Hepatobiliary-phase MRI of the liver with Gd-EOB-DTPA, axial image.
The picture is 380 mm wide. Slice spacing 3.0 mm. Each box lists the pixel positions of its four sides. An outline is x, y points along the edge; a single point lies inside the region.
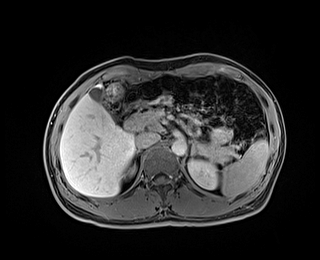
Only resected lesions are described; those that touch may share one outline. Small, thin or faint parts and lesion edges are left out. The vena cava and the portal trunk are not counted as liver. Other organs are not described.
Liver: left=60, top=94, right=133, bottom=197. The spleen is seen at outline (260, 140) (263, 140) (267, 145) (267, 155) (259, 173) (242, 191) (231, 195) (226, 195) (222, 188) (224, 171) (229, 166) (241, 160) (248, 150).